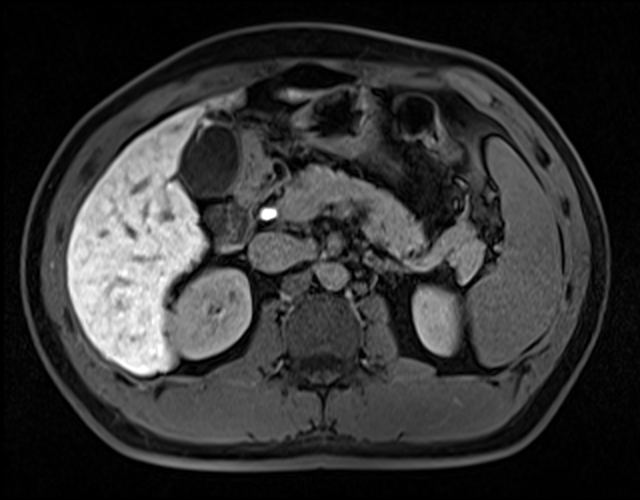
Gd-EOB-DTPA MRI, hepatobiliary phase, before liver resection, axial slice.
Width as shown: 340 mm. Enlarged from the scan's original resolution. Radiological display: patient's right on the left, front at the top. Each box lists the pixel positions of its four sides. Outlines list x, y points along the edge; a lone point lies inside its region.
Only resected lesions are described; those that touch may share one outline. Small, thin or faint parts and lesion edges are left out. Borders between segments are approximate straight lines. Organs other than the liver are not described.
Segment IV (left medial section): outline (196, 106) (201, 108) (201, 113) (195, 120) (195, 123) (191, 128) (191, 133) (186, 141) (186, 138) (178, 129) (178, 126) (172, 121) (172, 118) (190, 108) (195, 108). Segment V (right anterior section, inferior): outline (168, 118) (185, 138) (171, 179) (189, 198) (197, 214) (203, 243) (76, 235) (76, 218) (108, 168) (136, 138). Segment VI (right posterior section, inferior) is seen at outline (72, 234) (201, 244) (197, 257) (167, 284) (161, 298) (161, 335) (171, 358) (167, 369) (153, 373) (130, 371) (106, 357) (88, 337) (68, 287) (68, 248).
No resected lesion lies on this slice.